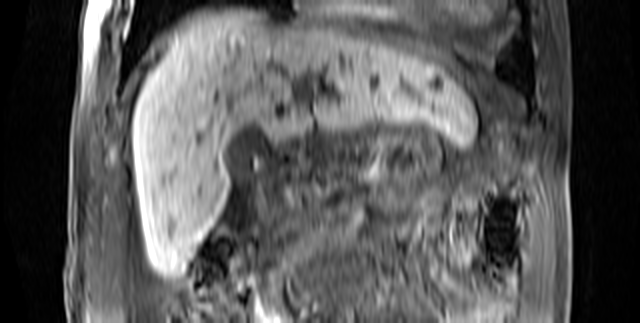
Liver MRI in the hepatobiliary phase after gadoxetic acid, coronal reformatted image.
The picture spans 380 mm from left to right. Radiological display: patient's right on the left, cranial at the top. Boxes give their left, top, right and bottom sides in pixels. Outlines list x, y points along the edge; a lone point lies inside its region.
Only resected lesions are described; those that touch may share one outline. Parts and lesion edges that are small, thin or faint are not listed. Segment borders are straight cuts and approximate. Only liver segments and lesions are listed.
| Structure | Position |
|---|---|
| segment 2 | (346, 58) |
| segment 3 | (442, 103) |
| segment 4 | (271, 56) |
| segment 5 | (182, 181) |
| segment 8 | (202, 68) |
No resected lesion lies on this slice.